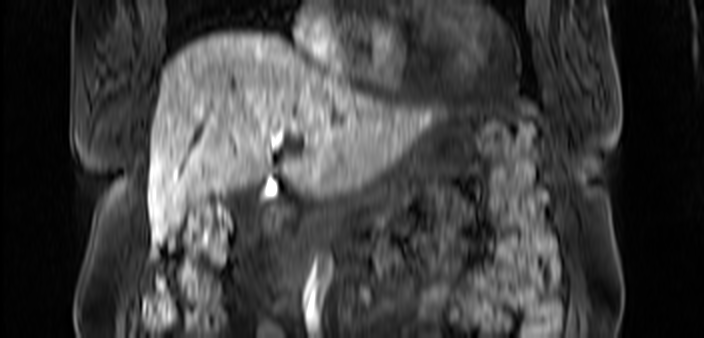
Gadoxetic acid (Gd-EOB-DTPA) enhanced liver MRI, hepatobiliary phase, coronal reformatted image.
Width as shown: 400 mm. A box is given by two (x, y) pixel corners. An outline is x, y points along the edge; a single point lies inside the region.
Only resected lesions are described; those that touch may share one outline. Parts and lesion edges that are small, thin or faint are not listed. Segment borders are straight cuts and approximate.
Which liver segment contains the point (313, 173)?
Segment III (left lateral section, inferior).
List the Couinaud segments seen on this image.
Segments II, III, IV, V and VIII.
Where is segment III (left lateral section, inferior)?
Outline (300, 153) (400, 153) (401, 157) (384, 173) (377, 173) (372, 184) (363, 184) (361, 194) (298, 194) (288, 180) (282, 178) (282, 164) (285, 158) (299, 158).
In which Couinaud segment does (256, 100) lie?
Segment IV (left medial section).
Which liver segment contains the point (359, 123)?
Segment II (left lateral section, superior).
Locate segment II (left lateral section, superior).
Outline (325, 79) (348, 79) (367, 95) (414, 100) (417, 106) (442, 106) (447, 114) (441, 117) (440, 126) (429, 126) (410, 142) (406, 152) (300, 152) (330, 120) (322, 109) (332, 98).